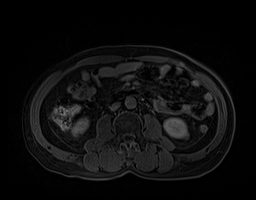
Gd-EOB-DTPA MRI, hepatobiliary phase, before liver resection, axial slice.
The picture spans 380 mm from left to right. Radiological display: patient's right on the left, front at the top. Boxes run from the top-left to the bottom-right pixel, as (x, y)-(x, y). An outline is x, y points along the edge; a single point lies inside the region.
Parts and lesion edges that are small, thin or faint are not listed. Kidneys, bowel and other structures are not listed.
On this slice:
- Right paraspinal muscle group: outline (107, 148) (113, 149) (117, 154) (122, 154) (122, 167) (116, 171) (106, 170) (101, 166) (98, 167) (98, 171) (88, 170) (85, 167) (84, 156) (89, 152) (95, 153) (98, 156) (103, 150)
- Left paraspinal muscle group: outline (149, 144) (156, 145) (155, 152) (157, 154) (161, 149) (164, 149) (172, 155) (171, 168) (163, 172) (159, 172) (157, 166) (155, 166) (152, 170) (140, 170) (135, 167) (133, 163) (135, 157) (137, 154) (144, 152)